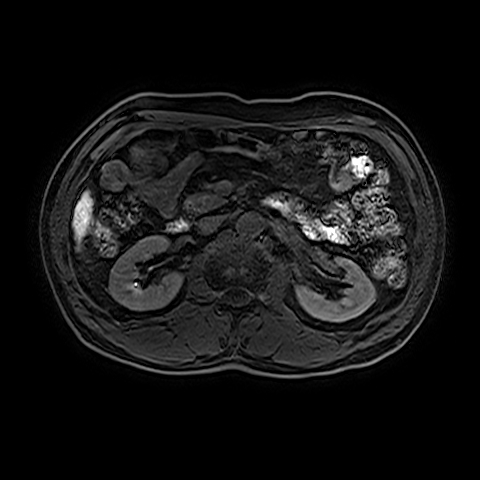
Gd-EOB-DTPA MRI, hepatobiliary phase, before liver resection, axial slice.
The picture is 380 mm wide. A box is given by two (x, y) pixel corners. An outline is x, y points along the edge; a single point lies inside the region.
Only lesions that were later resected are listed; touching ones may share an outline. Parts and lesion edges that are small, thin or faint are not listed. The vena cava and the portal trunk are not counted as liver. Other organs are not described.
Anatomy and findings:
- Liver: outline (85, 193) (88, 194) (91, 200) (90, 214) (82, 235) (78, 237) (73, 224) (74, 215) (75, 209)
- Right paraspinal muscle group: outline (193, 309) (210, 312) (219, 317) (226, 316) (229, 319) (230, 329) (227, 335) (219, 336) (220, 350) (204, 351) (187, 357) (163, 357) (139, 349) (130, 341) (131, 334) (141, 328) (165, 325)
- Left paraspinal muscle group: outline (266, 312) (275, 317) (290, 320) (303, 331) (342, 344) (346, 348) (345, 353) (316, 364) (288, 363) (253, 354) (248, 349) (249, 341) (239, 332) (239, 325) (246, 318) (259, 317)